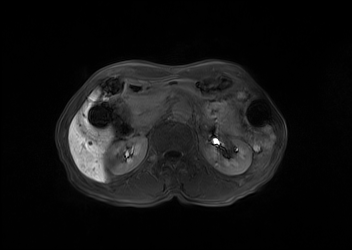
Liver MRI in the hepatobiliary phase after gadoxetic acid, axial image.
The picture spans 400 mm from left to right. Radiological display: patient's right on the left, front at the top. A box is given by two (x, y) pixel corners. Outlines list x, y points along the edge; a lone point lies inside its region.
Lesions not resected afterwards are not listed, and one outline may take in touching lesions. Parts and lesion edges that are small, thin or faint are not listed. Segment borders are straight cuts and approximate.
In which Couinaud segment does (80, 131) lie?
Couinaud segment V.
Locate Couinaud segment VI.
Outline (107, 141) (111, 141) (111, 142) (108, 144) (103, 154) (105, 179) (100, 181) (87, 176) (76, 166) (68, 143).
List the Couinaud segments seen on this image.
Couinaud segments V and VI.
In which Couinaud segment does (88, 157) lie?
Couinaud segment VI.